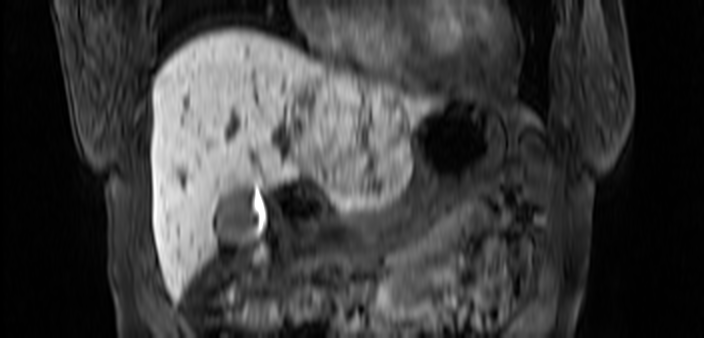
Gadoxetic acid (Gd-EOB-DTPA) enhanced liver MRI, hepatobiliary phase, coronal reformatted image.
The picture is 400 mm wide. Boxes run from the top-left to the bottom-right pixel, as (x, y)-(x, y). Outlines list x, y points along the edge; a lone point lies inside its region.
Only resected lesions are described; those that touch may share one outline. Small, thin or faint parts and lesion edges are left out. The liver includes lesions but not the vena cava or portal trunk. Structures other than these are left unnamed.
{"liver": "outline (211, 26) (262, 26) (327, 69) (380, 79) (439, 104) (413, 128) (413, 172) (405, 194) (390, 210) (337, 210) (310, 173) (288, 184) (228, 179) (211, 223) (215, 252) (197, 265) (173, 305) (152, 225) (152, 85) (174, 48)", "liver lesion": "outline (317, 79) (354, 79) (371, 90) (388, 90) (395, 100) (410, 100) (415, 111) (429, 112) (415, 122) (413, 172) (390, 210) (337, 210) (318, 188) (314, 165) (290, 146) (288, 101) (300, 85) (314, 85); longest diameter 87 mm here"}